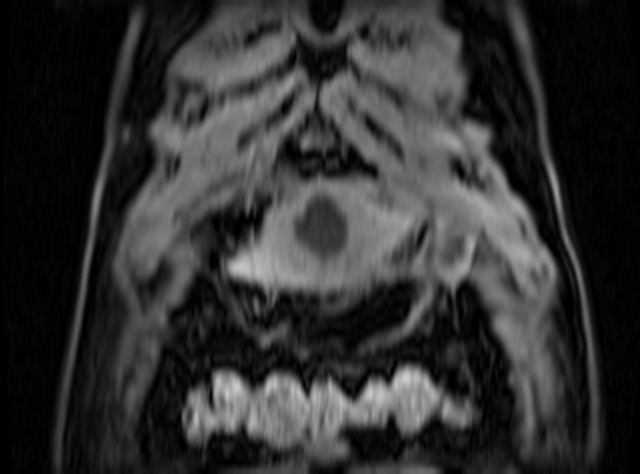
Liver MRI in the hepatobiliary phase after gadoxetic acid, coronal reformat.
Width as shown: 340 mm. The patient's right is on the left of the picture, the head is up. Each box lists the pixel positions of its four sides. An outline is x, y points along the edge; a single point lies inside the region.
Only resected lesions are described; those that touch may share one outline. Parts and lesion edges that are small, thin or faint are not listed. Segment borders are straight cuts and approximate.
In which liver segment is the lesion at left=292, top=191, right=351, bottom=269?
Segment 3.
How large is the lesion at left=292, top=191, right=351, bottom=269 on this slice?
About 43 mm.
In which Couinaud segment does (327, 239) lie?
Segment 3.
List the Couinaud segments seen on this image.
Segment 3.
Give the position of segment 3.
Outline (315, 184) (370, 184) (385, 211) (413, 212) (415, 222) (383, 268) (363, 275) (356, 289) (265, 289) (262, 282) (237, 282) (227, 275) (224, 258) (254, 248) (266, 212).